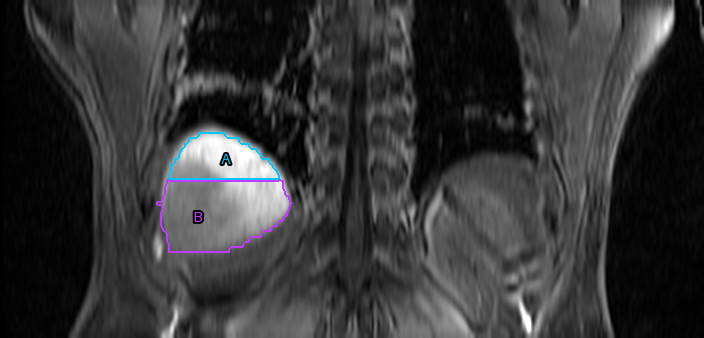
Gd-EOB-DTPA MRI, hepatobiliary phase, before liver resection, coronal reformatted image, with lettered outlines.
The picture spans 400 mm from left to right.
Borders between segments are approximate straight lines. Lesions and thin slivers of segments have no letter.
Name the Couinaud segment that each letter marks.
A: S7
B: S6